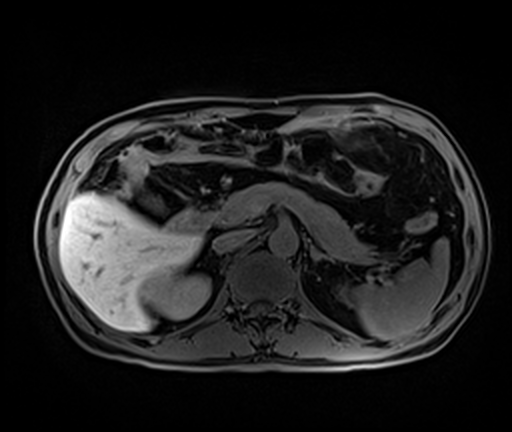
Hepatobiliary-phase MRI of the liver with Gd-EOB-DTPA, transverse slice.
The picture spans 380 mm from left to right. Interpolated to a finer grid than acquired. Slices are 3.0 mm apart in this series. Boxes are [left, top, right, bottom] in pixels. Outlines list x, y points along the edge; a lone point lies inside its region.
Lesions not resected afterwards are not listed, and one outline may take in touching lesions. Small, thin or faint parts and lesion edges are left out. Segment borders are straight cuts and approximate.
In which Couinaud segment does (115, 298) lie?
Segment 6.
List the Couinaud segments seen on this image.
Segments 5 and 6.